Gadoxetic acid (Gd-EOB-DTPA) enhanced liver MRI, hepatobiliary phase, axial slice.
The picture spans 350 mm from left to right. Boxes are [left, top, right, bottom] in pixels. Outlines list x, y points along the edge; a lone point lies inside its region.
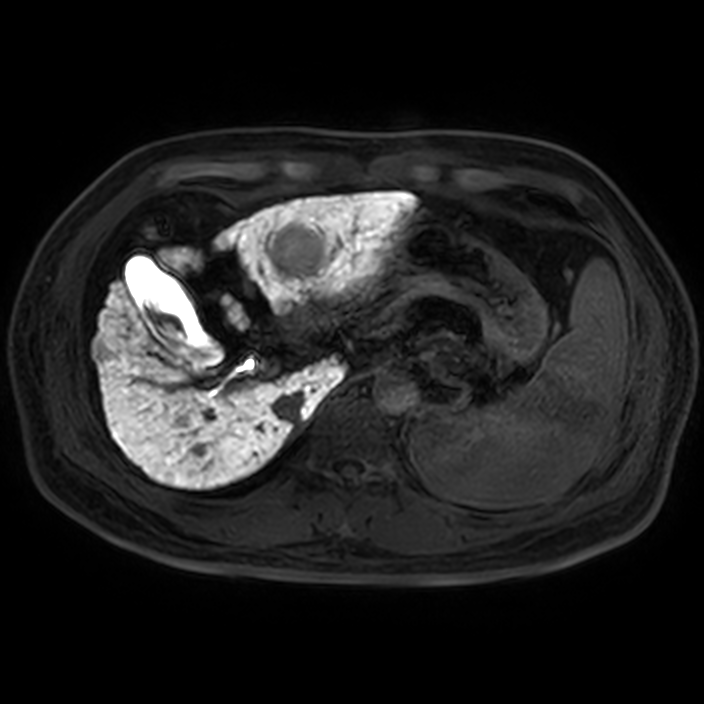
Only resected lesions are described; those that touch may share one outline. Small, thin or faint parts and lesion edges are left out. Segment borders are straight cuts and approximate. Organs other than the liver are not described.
Located structures:
- Segment I (caudate lobe): outline 330,358 343,366 343,377 304,421 302,394 280,393 278,384 290,374
- Segment III (left lateral section, inferior): outline 366,192 403,192 413,198 413,205 403,212 389,234 377,271 351,289 331,295 304,291 295,299 274,301 252,277 232,241 230,230 262,210 294,200
- Segment IV (left medial section): (180, 258)
- Segment V (right anterior section, inferior): outline 118,278 147,334 151,355 181,370 196,390 214,396 231,396 260,386 273,386 275,391 118,443 106,417 94,359 102,298 106,288
- Segment VI (right posterior section, inferior): outline 276,390 269,413 276,420 291,424 293,429 269,463 261,469 256,467 239,481 211,489 180,489 152,479 120,445
- Hepatic lesion: outline 288,224 301,224 317,234 321,242 321,263 315,273 290,277 276,269 272,246 276,236; lying in segment III; longest diameter 28 mm here; hypointense to the surrounding liver